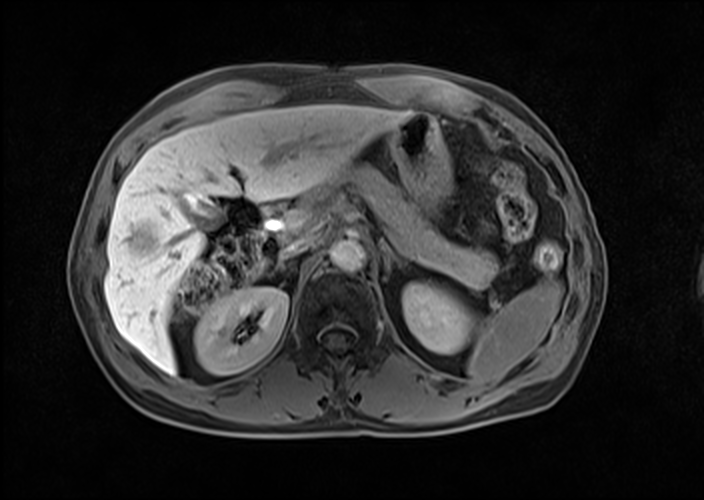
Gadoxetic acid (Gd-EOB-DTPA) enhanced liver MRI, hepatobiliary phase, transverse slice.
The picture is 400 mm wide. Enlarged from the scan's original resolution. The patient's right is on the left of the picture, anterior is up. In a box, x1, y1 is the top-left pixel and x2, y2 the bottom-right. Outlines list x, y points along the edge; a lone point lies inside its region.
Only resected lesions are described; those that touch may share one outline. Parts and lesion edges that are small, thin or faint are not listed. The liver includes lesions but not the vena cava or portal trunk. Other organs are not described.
The liver is seen at outline 304,104 353,104 413,115 395,129 366,141 345,167 295,197 250,201 241,195 214,197 193,189 173,190 175,203 205,234 207,247 181,272 173,290 167,333 177,377 170,377 120,335 104,299 106,240 122,180 150,148 194,126 242,112. The spleen is seen at outline 540,284 559,286 559,301 547,331 537,338 535,345 508,361 497,375 474,377 472,358 482,330 492,320 497,320 520,294. The right paraspinal musculature lies at x1=214 y1=364 x2=329 y2=419. Left paraspinal musculature: x1=346 y1=360 x2=463 y2=419. The hepatic lesion is seen at x1=128 y1=222 x2=159 y2=253, measuring 18 mm on this slice, darker than the surrounding parenchyma.